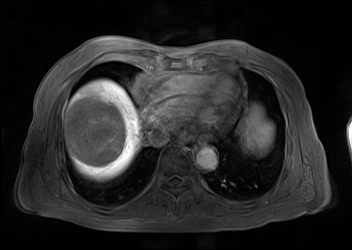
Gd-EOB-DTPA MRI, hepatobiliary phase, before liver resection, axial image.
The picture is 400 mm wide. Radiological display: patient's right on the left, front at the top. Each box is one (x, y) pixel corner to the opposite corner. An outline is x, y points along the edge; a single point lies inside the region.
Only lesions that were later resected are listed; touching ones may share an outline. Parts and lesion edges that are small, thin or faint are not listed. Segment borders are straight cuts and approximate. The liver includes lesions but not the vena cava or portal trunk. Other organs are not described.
Liver: (65, 81) to (137, 179). Lesion: (65, 95) to (125, 167), located in S8 with extension into S7, longest diameter 87 mm here, hypointense relative to the liver.